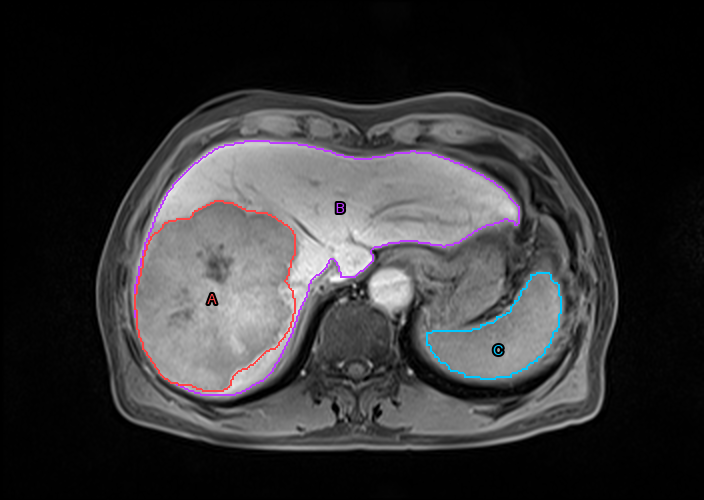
Preoperative liver MRI, hepatobiliary phase (gadoxetate), transverse slice, with regions outlined and lettered.
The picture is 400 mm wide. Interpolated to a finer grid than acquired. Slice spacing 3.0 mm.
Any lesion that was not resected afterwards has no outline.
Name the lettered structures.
A: liver lesion (later resected)
B: liver
C: spleen